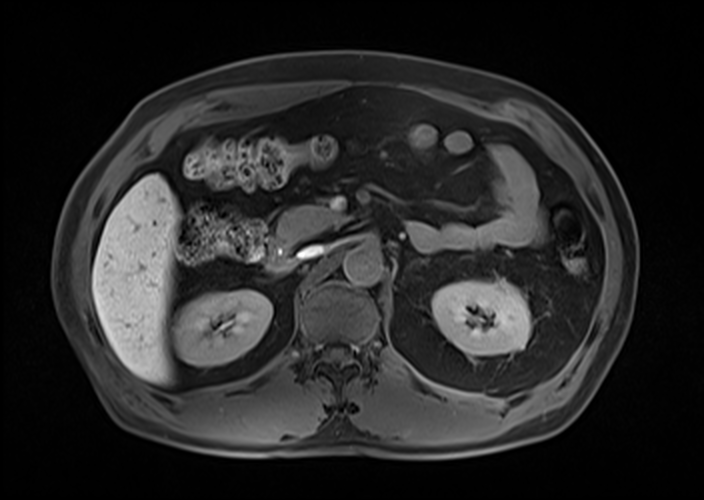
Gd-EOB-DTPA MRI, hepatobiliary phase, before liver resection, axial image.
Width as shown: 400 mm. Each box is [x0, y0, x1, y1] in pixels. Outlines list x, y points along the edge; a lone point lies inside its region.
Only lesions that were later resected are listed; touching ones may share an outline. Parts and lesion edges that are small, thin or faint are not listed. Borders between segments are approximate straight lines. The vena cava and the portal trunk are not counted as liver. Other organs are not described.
Liver: [92, 174, 179, 383]. The right paraspinal musculature lies at [178, 374, 331, 439]. The left paraspinal musculature occupies [346, 372, 499, 439].
No lesion that was later resected is cut by this slice.